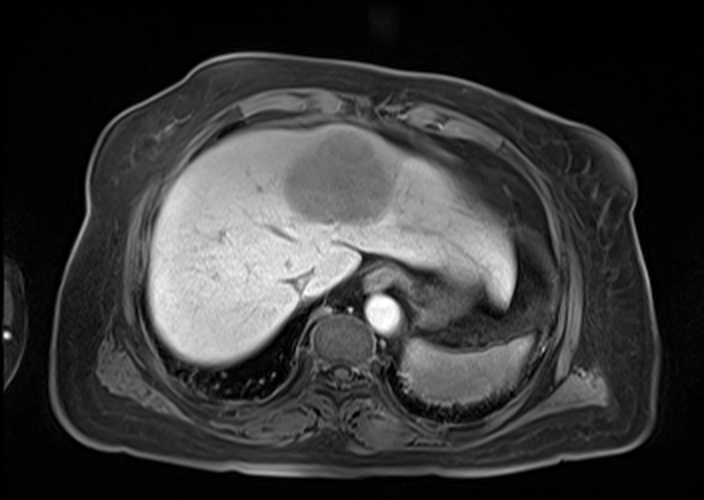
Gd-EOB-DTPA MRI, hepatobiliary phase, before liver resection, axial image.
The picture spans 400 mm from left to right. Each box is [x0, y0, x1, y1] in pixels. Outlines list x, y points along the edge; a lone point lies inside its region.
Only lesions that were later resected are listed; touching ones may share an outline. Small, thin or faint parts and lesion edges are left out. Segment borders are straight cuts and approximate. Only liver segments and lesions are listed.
Segment 1 is seen at outline 338,244 357,250 361,256 359,265 327,291 319,295 302,295 304,284 314,271 314,258 322,250. Segment 2 is seen at outline 332,124 359,126 408,156 425,158 441,166 471,194 515,252 515,285 505,305 498,305 492,299 485,279 454,275 435,267 420,267 391,255 366,253 349,243 328,247. Segment 4 occupies outline 330,124 329,225 327,247 319,253 182,175 192,162 234,134 258,130 315,130. Segment 7: outline 150,284 291,284 297,292 297,305 279,329 251,351 225,363 196,363 184,359 160,337 150,317. Segment 8: outline 180,174 315,252 311,271 292,277 289,283 150,283 152,234 164,196. Hepatic lesion: outline 334,126 349,126 369,134 381,157 395,172 389,207 371,221 314,221 300,215 288,197 288,164, in segment 2 with extension into segment 4, 63 mm across on this slice, hypointense relative to the liver.